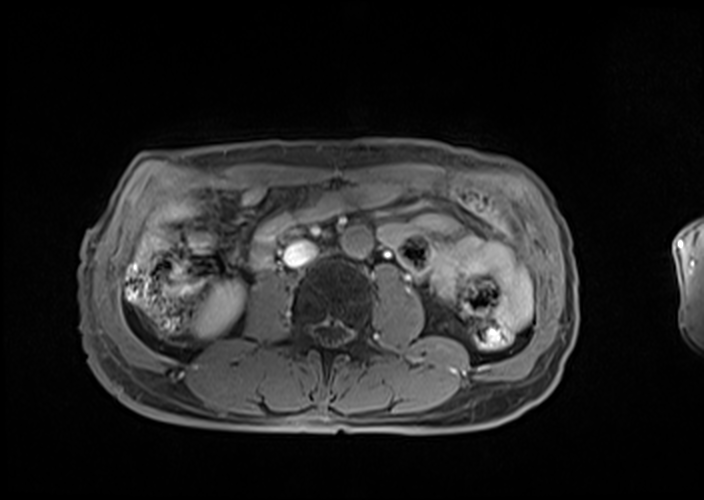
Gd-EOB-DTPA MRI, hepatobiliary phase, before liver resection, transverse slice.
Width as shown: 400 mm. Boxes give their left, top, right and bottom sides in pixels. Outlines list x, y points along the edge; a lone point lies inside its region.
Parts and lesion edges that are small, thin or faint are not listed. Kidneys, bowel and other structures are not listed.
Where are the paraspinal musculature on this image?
The right paraspinal musculature is seen at outline (254, 356) (279, 358) (286, 364) (311, 362) (315, 366) (315, 383) (303, 394) (305, 403) (289, 411) (270, 411) (256, 397) (251, 402) (253, 411) (236, 411) (202, 401) (188, 389) (188, 376) (194, 368) (214, 362) (229, 364). Left paraspinal musculature: outline (376, 362) (449, 376) (453, 378) (453, 389) (441, 401) (409, 411) (388, 411) (387, 403) (367, 411) (336, 409) (330, 391) (336, 374) (344, 368) (369, 368).